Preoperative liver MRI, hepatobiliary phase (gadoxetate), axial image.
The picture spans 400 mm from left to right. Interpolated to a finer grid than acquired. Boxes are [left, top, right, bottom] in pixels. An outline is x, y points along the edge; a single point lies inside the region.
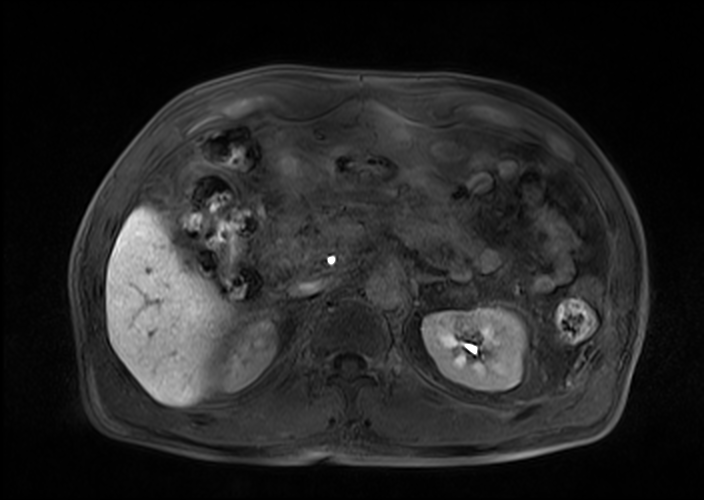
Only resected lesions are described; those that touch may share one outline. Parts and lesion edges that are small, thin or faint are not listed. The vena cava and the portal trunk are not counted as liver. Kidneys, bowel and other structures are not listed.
Liver: [106, 210, 219, 405]. Right back muscle group (paraspinal): (293, 415). The left back muscle group (paraspinal) occupies [356, 384, 501, 441].